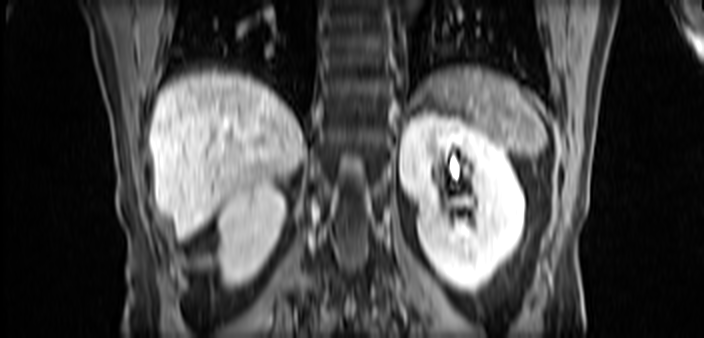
Liver MRI in the hepatobiliary phase after gadoxetic acid, coronal reformatted image.
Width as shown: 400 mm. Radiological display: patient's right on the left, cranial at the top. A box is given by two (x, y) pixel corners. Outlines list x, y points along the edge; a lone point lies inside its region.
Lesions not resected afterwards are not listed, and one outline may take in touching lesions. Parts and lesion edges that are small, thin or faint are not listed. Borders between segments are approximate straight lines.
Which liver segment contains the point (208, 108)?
Segment VII.
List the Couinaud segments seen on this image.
Segments VI and VII.
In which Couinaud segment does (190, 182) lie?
Segment VI.